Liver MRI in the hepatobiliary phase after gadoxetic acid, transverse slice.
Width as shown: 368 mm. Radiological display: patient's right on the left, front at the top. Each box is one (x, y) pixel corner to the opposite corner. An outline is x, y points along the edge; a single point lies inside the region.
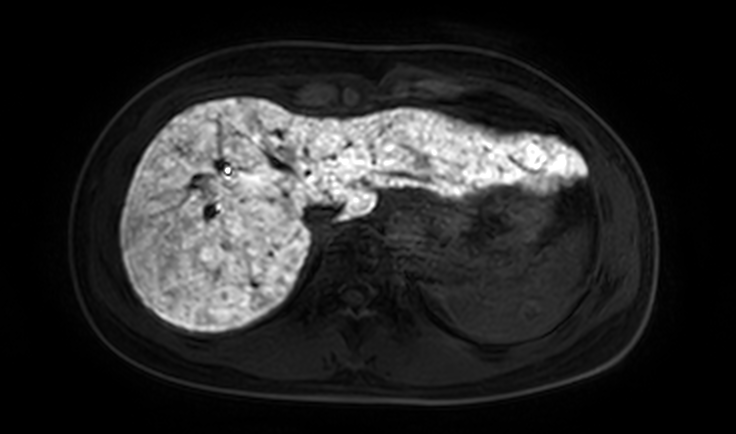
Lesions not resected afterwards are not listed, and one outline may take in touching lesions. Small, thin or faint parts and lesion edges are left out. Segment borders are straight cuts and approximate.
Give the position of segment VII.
Outline 302,226 309,228 309,245 297,283 275,309 235,327 188,331 170,323 134,293 126,273.
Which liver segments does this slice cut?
Segments I, II, IV, VII and VIII.
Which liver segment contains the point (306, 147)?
Segment IV.
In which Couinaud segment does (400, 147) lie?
Segment II.
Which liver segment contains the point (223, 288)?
Segment VII.